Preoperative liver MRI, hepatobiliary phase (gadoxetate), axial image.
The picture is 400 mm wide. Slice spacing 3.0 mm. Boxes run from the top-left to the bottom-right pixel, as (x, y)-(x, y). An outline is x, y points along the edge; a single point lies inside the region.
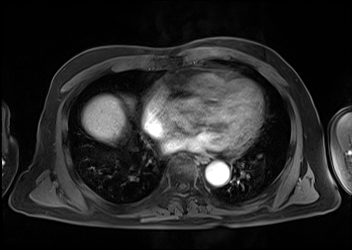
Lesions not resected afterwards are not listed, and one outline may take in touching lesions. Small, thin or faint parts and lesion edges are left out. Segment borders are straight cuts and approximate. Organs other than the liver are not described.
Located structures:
- Segment 4: (106, 106)
- Segment 8: (102, 128)
No resected lesion lies on this slice.